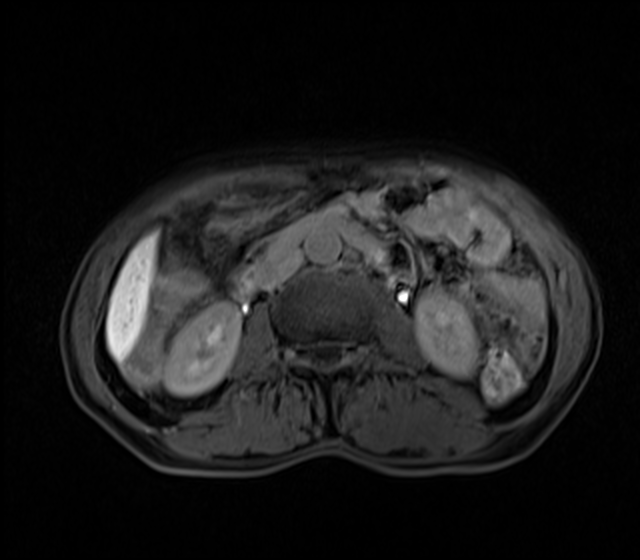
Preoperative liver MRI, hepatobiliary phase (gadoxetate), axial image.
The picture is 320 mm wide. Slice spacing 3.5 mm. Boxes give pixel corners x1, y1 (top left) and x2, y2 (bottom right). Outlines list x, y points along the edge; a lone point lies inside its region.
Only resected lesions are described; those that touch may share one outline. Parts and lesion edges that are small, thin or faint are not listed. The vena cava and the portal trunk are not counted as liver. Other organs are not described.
The liver is seen at outline 154,228 161,233 155,242 145,292 145,319 127,355 116,361 108,347 108,314 114,290 130,254. The right paraspinal muscle group (erector spinae) occupies x1=170 y1=386 x2=309 y2=453. Left paraspinal muscle group (erector spinae): x1=342 y1=380 x2=485 y2=453.
No resected lesion lies on this slice.